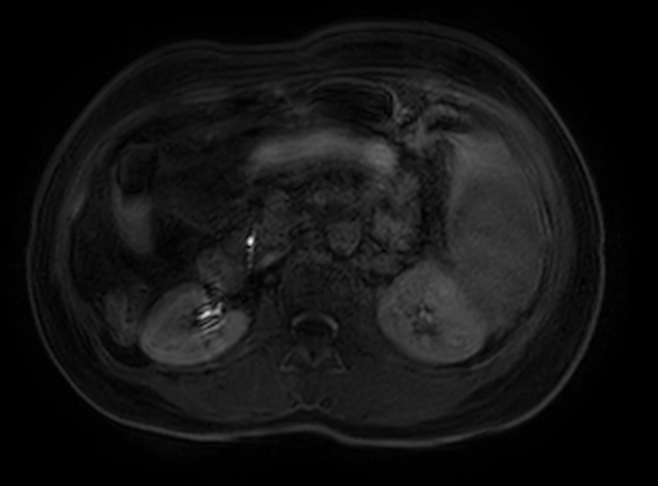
Liver MRI in the hepatobiliary phase after gadoxetic acid, transverse slice.
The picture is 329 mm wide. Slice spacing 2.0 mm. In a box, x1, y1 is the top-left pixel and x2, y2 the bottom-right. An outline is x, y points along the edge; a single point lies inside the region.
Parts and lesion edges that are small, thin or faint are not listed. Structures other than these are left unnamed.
The spleen lies at x1=450 y1=142 x2=545 y2=323.